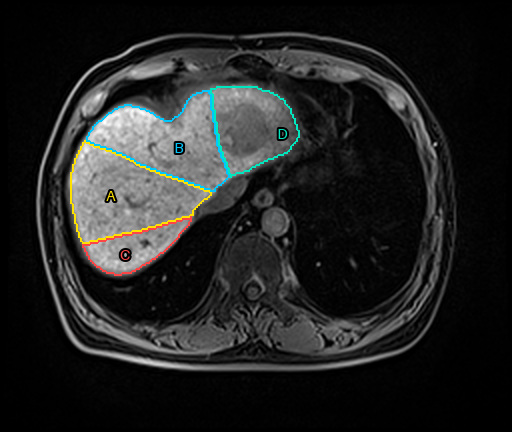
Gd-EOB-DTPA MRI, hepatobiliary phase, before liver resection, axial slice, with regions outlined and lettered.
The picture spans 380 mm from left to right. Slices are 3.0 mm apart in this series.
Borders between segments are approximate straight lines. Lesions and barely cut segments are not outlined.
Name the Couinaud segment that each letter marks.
A: S8
B: S4
C: S7
D: S2